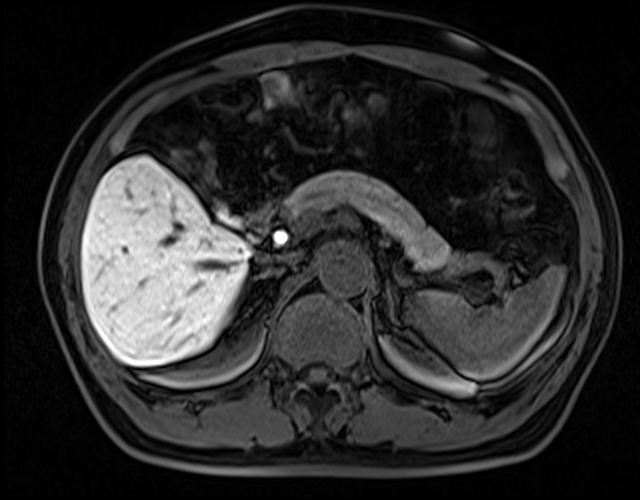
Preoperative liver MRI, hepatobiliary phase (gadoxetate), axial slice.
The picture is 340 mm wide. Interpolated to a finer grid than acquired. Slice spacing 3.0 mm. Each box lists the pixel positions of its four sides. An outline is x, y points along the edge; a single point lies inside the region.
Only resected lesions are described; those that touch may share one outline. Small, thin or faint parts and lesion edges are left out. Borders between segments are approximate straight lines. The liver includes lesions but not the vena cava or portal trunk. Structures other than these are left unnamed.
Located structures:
- Liver: left=80, top=154, right=253, bottom=367
- Spleen: outline (554, 264) (565, 268) (565, 279) (551, 317) (519, 357) (499, 373) (483, 377) (466, 375) (447, 355) (430, 345) (408, 317) (414, 300) (424, 290) (451, 292) (480, 310) (501, 306) (504, 300) (514, 297) (514, 292) (533, 284)
This slice passes through no resected lesion.